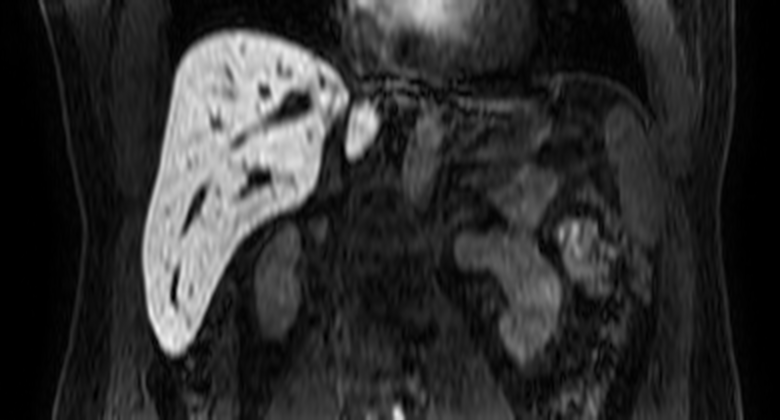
Gd-EOB-DTPA MRI, hepatobiliary phase, before liver resection, coronal reformat.
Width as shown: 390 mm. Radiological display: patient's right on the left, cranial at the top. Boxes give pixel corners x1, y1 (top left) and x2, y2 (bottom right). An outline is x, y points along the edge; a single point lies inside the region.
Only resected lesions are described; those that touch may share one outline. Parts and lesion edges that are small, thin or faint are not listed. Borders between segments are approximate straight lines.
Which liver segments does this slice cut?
S1, S5, S6, S7 and S8.
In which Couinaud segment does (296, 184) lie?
S6.
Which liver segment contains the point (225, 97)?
S8.